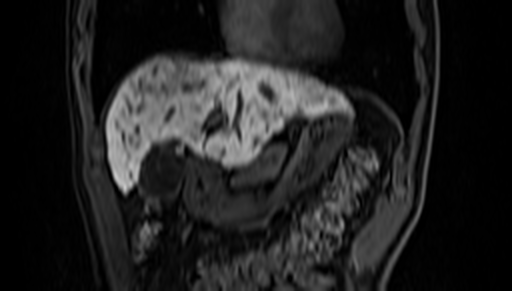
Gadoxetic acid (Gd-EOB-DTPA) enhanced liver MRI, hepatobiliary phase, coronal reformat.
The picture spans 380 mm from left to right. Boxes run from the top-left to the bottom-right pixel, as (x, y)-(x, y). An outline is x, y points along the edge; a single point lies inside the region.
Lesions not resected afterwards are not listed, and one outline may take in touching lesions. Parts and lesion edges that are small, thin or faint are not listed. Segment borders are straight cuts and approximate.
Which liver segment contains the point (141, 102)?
Segment 8.
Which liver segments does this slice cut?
Segments 2, 3, 4, 5 and 8.
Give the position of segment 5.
Outline (106, 129) (165, 129) (165, 140) (155, 140) (149, 146) (139, 166) (137, 180) (128, 189) (121, 189) (114, 180) (108, 160).